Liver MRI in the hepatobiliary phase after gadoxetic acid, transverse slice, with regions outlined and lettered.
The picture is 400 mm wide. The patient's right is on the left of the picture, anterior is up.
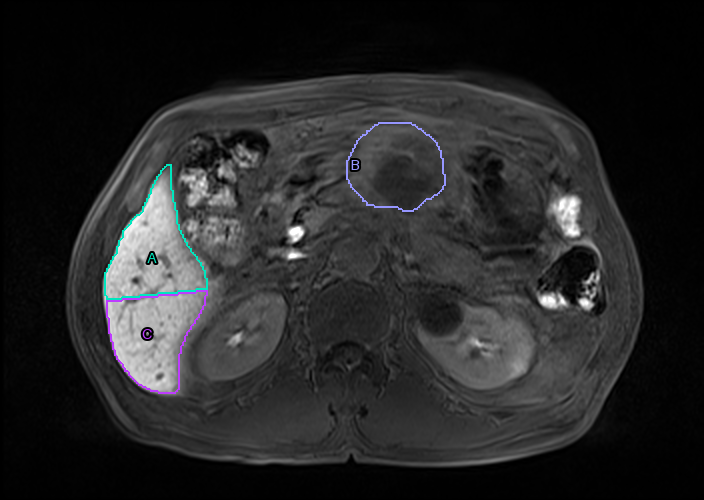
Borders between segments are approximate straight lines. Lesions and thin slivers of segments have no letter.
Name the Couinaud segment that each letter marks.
A: Couinaud segment V
B: Couinaud segment III
C: Couinaud segment VI